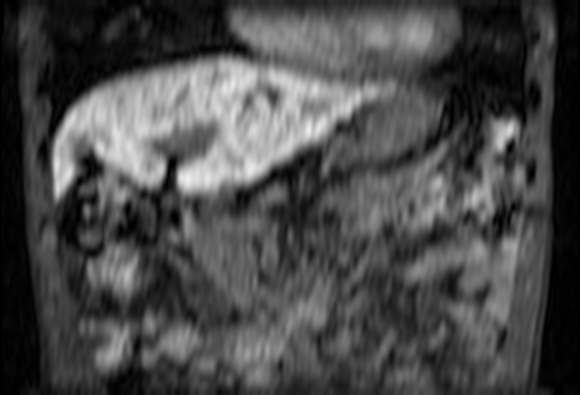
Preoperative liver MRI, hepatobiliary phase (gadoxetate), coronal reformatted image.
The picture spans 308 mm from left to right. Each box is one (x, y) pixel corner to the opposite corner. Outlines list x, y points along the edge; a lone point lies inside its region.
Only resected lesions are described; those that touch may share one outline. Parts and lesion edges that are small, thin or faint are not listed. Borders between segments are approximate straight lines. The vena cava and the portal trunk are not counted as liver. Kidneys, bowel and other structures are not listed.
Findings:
- Liver: (52, 59) to (377, 195)
No lesion that was later resected is cut by this slice.